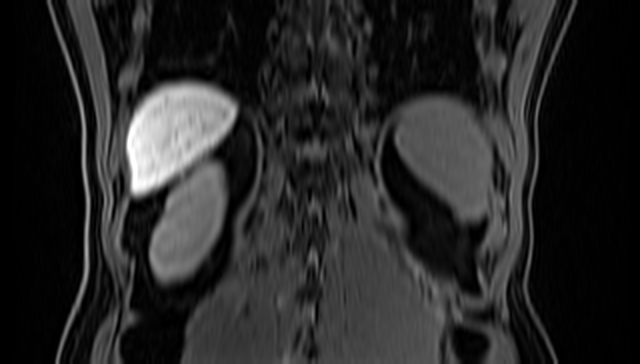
Gd-EOB-DTPA MRI, hepatobiliary phase, before liver resection, coronal reconstruction from the axial series.
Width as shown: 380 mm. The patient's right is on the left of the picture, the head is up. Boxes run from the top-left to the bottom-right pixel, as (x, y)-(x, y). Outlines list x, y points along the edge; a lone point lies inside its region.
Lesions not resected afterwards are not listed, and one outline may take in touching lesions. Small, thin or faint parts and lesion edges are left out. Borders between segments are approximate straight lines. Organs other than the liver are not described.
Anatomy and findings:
- Segment VI: (155, 153)
- Segment VII: (182, 104)
This slice passes through no resected lesion.